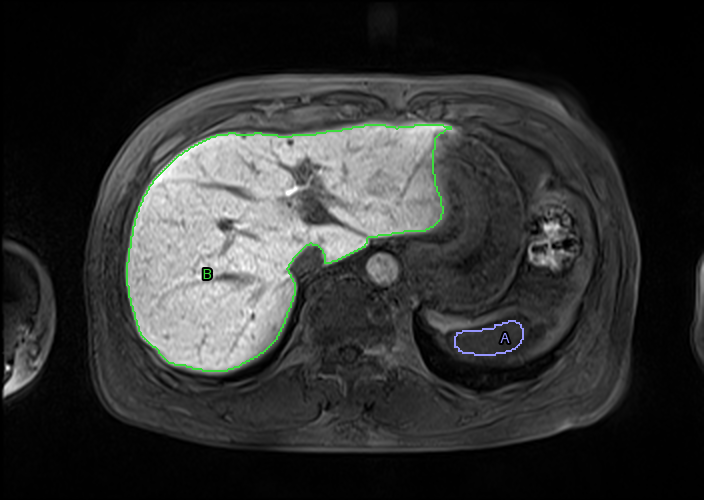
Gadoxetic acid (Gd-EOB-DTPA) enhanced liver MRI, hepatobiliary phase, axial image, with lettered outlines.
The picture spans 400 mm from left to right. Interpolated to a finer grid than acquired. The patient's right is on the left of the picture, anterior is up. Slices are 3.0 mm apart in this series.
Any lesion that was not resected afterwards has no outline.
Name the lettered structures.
A: spleen
B: liver